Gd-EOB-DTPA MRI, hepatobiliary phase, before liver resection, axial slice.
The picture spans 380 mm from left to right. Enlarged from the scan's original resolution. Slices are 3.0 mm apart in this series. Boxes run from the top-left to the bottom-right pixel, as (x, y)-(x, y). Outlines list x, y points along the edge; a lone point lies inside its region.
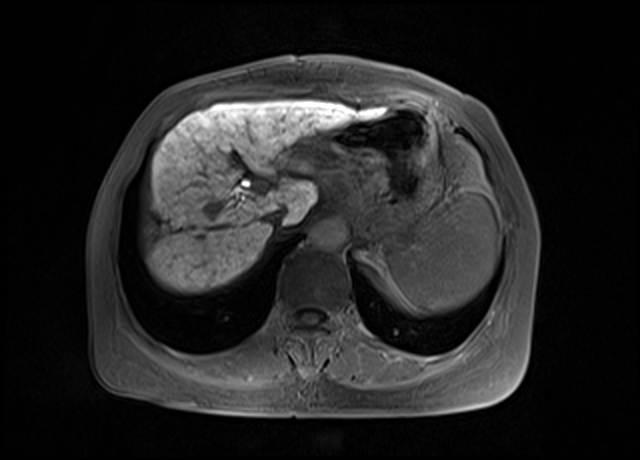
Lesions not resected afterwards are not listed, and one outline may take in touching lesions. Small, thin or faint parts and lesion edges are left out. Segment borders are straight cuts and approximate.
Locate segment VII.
(148, 218)-(271, 289).
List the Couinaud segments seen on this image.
Segments I, III, IV, VII and VIII.
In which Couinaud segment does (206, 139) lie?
Segment IV.
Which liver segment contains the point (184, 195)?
Segment VIII.